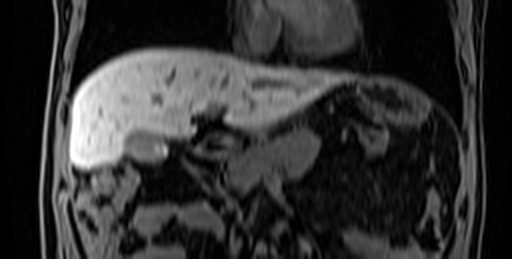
Gd-EOB-DTPA MRI, hepatobiliary phase, before liver resection, coronal reconstruction from the axial series.
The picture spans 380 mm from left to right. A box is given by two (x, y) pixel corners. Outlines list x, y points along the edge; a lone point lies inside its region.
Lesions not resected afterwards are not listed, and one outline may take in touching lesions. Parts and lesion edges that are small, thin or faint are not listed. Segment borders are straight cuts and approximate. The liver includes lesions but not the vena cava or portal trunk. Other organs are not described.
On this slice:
- Liver: outline (134, 49) (209, 49) (247, 65) (327, 69) (329, 73) (352, 73) (353, 79) (333, 84) (287, 116) (251, 128) (228, 124) (224, 104) (201, 108) (191, 114) (193, 132) (186, 137) (128, 133) (116, 161) (83, 169) (70, 156) (74, 98) (82, 82) (100, 65)
No resected lesion lies on this slice.